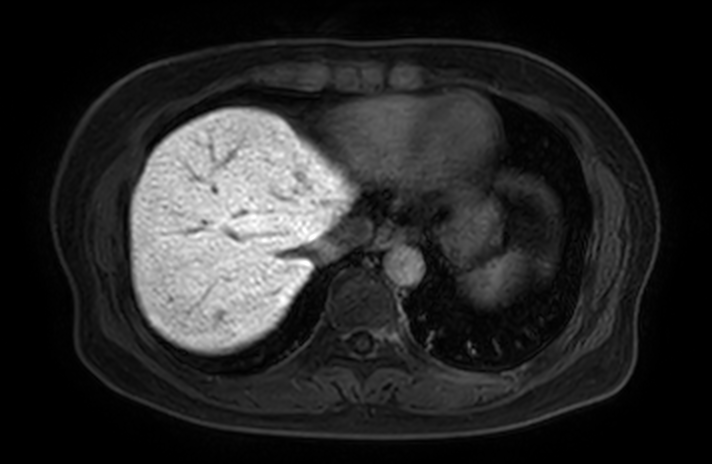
Preoperative liver MRI, hepatobiliary phase (gadoxetate), axial slice.
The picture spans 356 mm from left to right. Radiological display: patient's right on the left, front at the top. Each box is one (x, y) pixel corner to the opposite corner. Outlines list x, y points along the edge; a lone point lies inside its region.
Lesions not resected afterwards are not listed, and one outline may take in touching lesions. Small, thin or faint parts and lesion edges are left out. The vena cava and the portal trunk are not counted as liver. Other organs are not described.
Findings:
- Liver: (132, 108) to (347, 351)
- Spleen: (464, 254) to (525, 303)
No lesion that was later resected is cut by this slice.